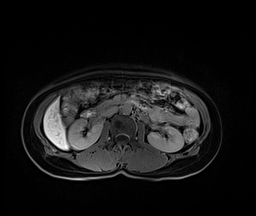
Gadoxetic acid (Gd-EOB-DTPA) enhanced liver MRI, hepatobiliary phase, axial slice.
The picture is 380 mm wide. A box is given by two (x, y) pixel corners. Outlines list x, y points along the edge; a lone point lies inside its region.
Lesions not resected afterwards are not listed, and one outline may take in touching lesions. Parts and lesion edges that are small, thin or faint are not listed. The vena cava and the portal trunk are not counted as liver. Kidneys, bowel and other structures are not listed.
Anatomy and findings:
- Liver: outline (56, 100) (58, 100) (58, 114) (60, 122) (64, 129) (65, 141) (67, 145) (66, 149) (63, 149) (57, 146) (46, 135) (44, 129) (45, 113)
- Right paraspinal muscle group (erector spinae): outline (99, 149) (104, 149) (107, 151) (116, 150) (119, 152) (120, 157) (113, 168) (105, 171) (88, 169) (86, 167) (83, 167) (76, 158) (77, 154) (79, 153) (90, 153)
- Left paraspinal muscle group (erector spinae): outline (137, 149) (164, 154) (167, 156) (168, 160) (163, 166) (153, 170) (141, 170) (131, 168) (128, 166) (126, 161) (125, 153) (127, 151) (133, 152)